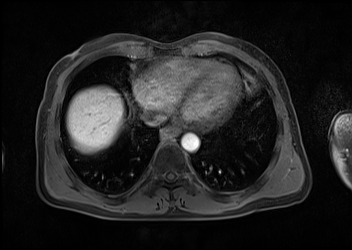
Liver MRI in the hepatobiliary phase after gadoxetic acid: 7 axial slices through the liver, ordered from head to feet.
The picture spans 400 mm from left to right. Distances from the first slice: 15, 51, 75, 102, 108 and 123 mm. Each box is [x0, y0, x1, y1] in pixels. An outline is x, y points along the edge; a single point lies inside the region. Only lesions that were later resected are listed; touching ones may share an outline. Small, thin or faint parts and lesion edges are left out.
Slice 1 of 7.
Seen here: the liver.
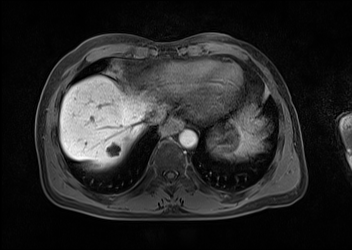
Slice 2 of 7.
Seen here: the liver.
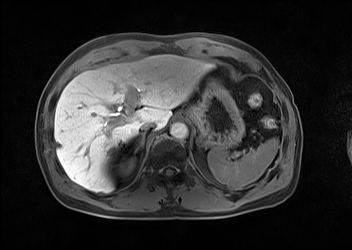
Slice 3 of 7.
Seen here: the liver.
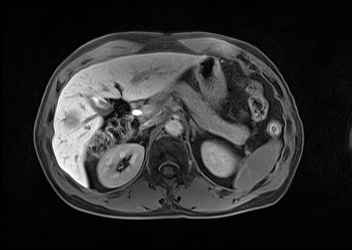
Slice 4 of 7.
Seen here: the liver. Liver lesion at [64, 111, 79, 126], longest diameter 18 mm here, hypointense to the surrounding liver.
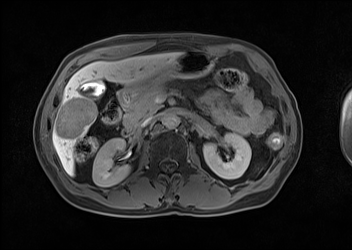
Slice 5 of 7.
Seen here: the liver. Liver lesion at [55, 97, 97, 138], longest diameter 56 mm here, hypointense relative to the liver.
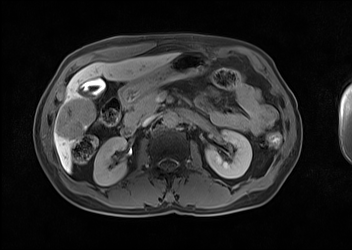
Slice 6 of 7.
Seen here: the liver. Liver lesion at [56, 98, 97, 140], 54 mm across on this slice, hypointense relative to the liver.
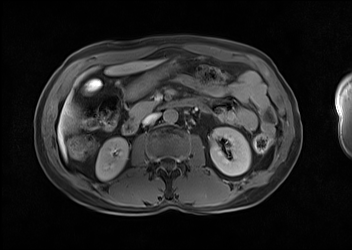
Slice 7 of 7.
Seen here: the liver. Liver lesion at [61, 107, 81, 133], 33 mm across on this slice, hypointense to the surrounding liver.
Summary: liver lesion, up to 56 mm across; later resected. Pathology after resection: hepatocellular carcinoma.